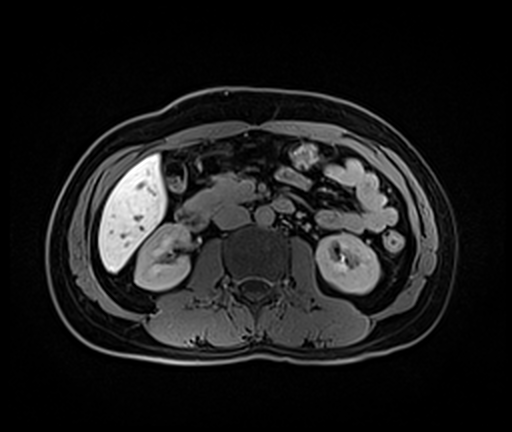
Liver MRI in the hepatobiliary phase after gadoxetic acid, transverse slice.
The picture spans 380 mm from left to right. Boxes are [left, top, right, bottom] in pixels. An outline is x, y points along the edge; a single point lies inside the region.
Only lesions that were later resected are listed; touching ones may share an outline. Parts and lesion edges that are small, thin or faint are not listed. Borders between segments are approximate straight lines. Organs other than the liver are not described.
Segment V is seen at [102, 156, 165, 221]. Segment VI lies at [98, 220, 159, 271].